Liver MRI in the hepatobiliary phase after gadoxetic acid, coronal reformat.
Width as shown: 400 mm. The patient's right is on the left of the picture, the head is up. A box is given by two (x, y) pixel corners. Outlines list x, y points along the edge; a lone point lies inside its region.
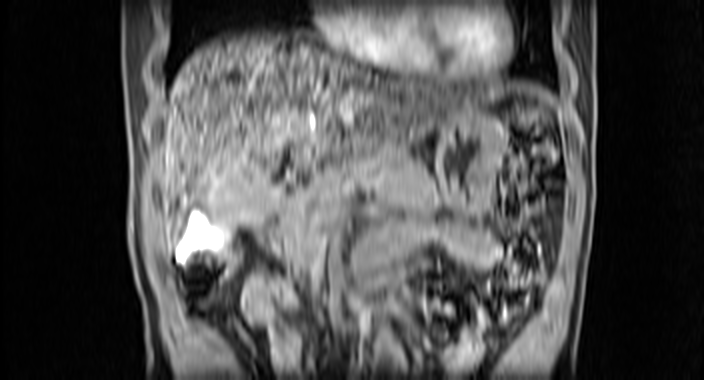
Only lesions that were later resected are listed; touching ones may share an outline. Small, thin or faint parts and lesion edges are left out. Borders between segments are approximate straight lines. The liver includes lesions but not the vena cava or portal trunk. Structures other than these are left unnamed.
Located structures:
- Liver: outline (227, 37) (318, 42) (375, 79) (466, 90) (467, 104) (437, 115) (408, 152) (363, 152) (346, 168) (312, 173) (283, 152) (271, 178) (287, 204) (272, 221) (209, 226) (197, 205) (184, 231) (165, 231) (174, 80) (201, 42)
- Liver lesion: outline (213, 169) (256, 169) (259, 174) (270, 174) (272, 179) (278, 179) (279, 215) (272, 221) (245, 221) (242, 226) (209, 226) (208, 217) (204, 215) (204, 191); located in segment IV; longest diameter 48 mm here